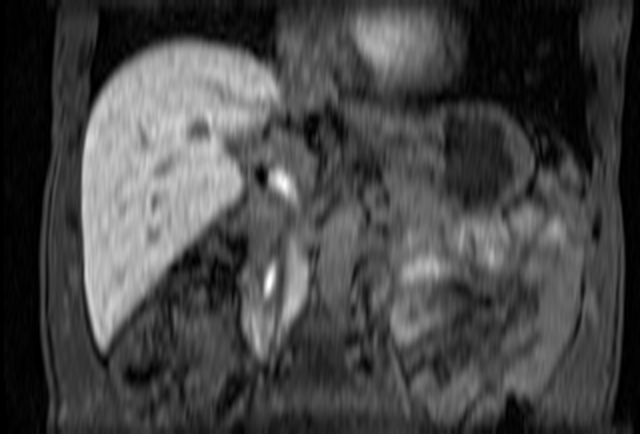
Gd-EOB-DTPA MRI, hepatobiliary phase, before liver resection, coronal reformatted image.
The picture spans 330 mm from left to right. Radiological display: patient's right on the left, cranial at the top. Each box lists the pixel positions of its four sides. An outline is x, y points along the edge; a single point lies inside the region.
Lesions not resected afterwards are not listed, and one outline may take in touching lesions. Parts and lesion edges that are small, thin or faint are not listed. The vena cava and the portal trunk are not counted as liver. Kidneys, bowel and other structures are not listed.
The liver lies at outline (157, 41) (240, 47) (282, 81) (285, 106) (273, 107) (275, 120) (245, 137) (261, 147) (243, 148) (235, 157) (245, 188) (227, 215) (215, 216) (199, 242) (189, 243) (163, 276) (153, 279) (113, 333) (104, 357) (84, 296) (80, 157) (92, 96) (129, 54).
No lesion that was later resected is cut by this slice.